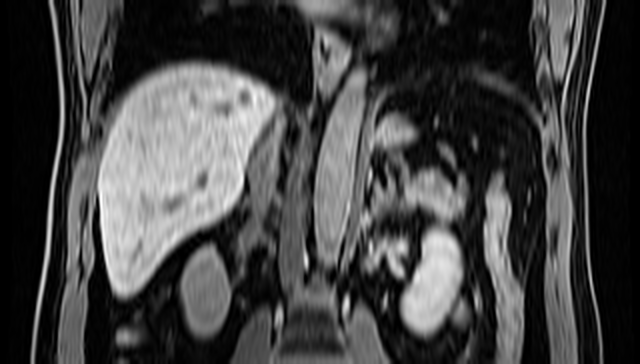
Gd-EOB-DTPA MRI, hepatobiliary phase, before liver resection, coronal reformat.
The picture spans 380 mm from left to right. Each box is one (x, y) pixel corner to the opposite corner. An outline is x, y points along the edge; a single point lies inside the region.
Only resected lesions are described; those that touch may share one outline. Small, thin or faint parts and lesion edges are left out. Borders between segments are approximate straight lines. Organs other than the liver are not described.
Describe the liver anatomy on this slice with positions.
Segment V: outline 103,161 223,162 217,168 223,178 215,188 213,200 217,205 209,208 217,216 207,216 197,223 194,232 180,237 128,297 119,297 114,291 104,256 98,190. Segment VI occupies outline 224,162 245,162 245,165 239,195 235,198 233,205 229,206 226,211 223,211 221,216 218,216 218,213 211,211 210,208 218,205 214,200 216,188 224,180 218,168 222,167. Segment VII: outline 198,61 210,61 213,66 226,66 229,71 238,71 241,76 258,81 269,92 271,109 246,161 224,161 224,147 216,125 222,107 208,87 202,84. Segment VIII occupies outline 181,61 197,61 201,84 207,87 221,107 215,125 223,147 223,161 105,161 108,137 126,97 153,71 164,71 167,66 178,66.
No lesion that was later resected is cut by this slice.